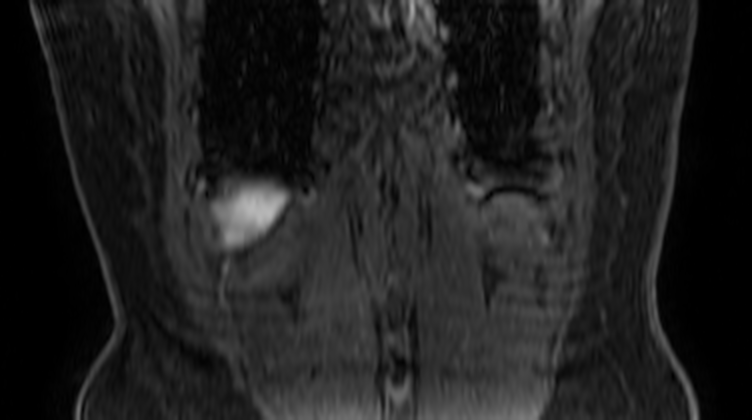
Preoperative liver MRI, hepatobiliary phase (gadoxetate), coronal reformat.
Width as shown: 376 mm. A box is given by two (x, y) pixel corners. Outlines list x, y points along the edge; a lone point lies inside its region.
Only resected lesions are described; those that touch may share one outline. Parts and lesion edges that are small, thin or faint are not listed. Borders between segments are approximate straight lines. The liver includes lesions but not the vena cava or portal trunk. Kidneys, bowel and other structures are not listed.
The liver lies at outline (253, 192) (278, 196) (281, 202) (262, 227) (247, 227) (240, 235) (231, 235) (230, 205) (239, 196) (250, 196).
No resected lesion lies on this slice.